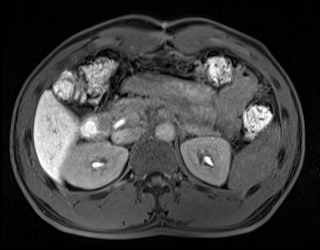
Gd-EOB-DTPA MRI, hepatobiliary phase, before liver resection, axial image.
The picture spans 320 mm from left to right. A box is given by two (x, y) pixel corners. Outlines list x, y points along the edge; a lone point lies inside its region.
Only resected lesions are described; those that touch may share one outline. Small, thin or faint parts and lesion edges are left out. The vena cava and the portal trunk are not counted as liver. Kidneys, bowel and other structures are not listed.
The liver is seen at (34, 91)-(77, 179). Spleen: (230, 125)-(278, 187). Right paraspinal muscle group (erector spinae): (73, 185)-(153, 227). The left paraspinal muscle group (erector spinae) lies at (161, 183)-(248, 225).
No resected lesion lies on this slice.